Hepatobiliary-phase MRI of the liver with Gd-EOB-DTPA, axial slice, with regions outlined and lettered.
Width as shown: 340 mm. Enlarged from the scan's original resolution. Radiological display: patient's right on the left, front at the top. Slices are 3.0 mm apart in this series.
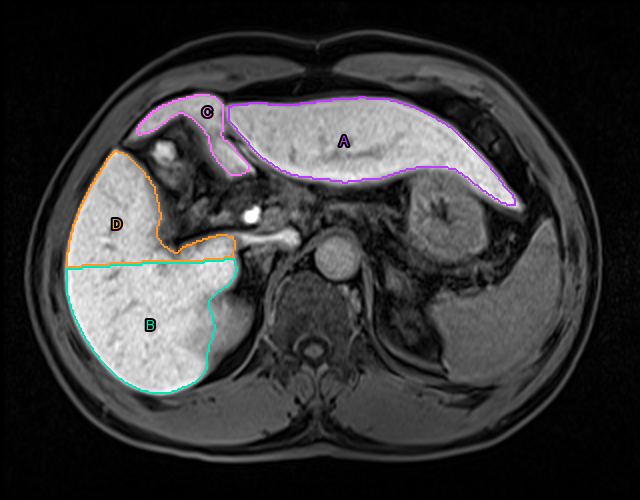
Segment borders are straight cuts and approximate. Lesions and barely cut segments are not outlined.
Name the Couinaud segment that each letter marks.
A: segment III (left lateral section, inferior)
B: segment VI (right posterior section, inferior)
C: segment IV (left medial section)
D: segment V (right anterior section, inferior)